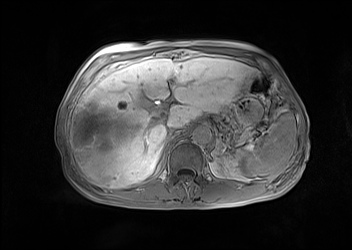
Preoperative liver MRI, hepatobiliary phase (gadoxetate), axial slice.
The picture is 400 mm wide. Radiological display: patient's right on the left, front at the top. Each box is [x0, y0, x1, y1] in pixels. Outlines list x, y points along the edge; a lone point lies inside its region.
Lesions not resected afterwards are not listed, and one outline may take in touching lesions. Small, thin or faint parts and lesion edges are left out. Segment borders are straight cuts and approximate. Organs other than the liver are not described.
Findings:
- Segment 1: [166, 104, 200, 127]
- Segment 3: [173, 57, 259, 113]
- Segment 4: outline 162,58 168,58 174,62 174,73 166,80 169,93 164,99 153,98 123,68 137,62
- Segment 7: outline 164,133 166,134 163,146 154,170 147,177 132,183 119,186 100,184 91,179 82,170 74,155 75,151
- Segment 8: outline 122,68 152,98 140,91 132,99 132,103 136,107 147,111 155,121 162,123 165,126 166,132 73,151 71,144 71,125 76,107 90,87 109,74
- Focal liver lesion: [72, 98, 135, 165]; located in segment 8 with extension into segment 7; longest diameter 78 mm here; hypointense relative to the liver